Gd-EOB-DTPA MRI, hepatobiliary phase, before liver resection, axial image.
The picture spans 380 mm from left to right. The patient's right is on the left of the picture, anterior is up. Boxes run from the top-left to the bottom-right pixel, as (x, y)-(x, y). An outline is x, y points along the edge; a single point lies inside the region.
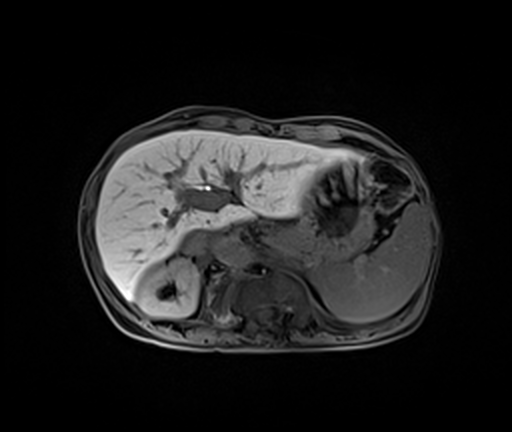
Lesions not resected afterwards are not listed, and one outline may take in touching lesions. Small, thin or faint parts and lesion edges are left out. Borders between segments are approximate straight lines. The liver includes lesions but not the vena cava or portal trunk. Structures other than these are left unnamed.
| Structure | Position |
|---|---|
| liver | outline (186, 130) (291, 140) (328, 150) (343, 150) (349, 157) (315, 172) (301, 192) (293, 215) (276, 217) (254, 211) (249, 219) (217, 229) (186, 229) (179, 234) (175, 247) (167, 255) (141, 270) (128, 299) (108, 275) (98, 247) (96, 230) (102, 188) (114, 164) (128, 150) (148, 140) |
| spleen | outline (410, 204) (421, 208) (427, 226) (425, 275) (411, 292) (405, 305) (391, 315) (371, 321) (342, 319) (328, 309) (316, 281) (318, 270) (327, 266) (328, 262) (355, 262) (358, 258) (373, 252) (392, 235) (404, 208) |
This slice passes through no resected lesion.